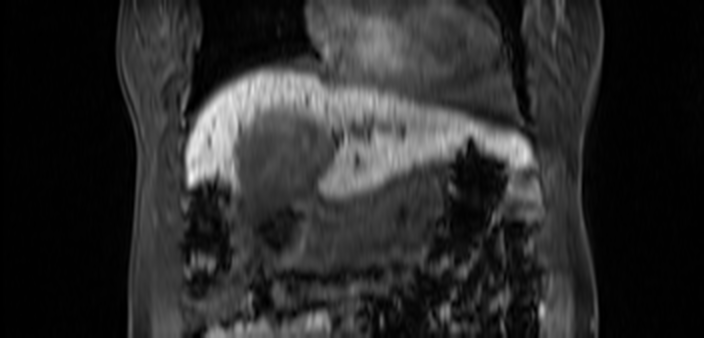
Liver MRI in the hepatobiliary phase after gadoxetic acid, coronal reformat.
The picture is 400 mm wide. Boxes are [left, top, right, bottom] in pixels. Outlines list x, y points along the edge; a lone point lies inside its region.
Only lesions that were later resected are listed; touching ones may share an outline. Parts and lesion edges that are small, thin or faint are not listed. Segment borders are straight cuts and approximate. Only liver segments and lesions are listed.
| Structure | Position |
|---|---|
| segment 2 | outline 344,85 373,85 375,90 392,90 395,95 416,100 419,106 442,106 445,111 460,111 471,120 338,120 |
| segment 3 | outline 338,121 482,121 485,127 520,132 533,162 515,163 465,136 447,157 401,168 372,189 324,194 320,180 344,141 344,133 336,130 |
| segment 4 | outline 261,69 314,74 321,85 341,90 329,133 337,138 333,162 297,186 298,200 243,200 228,194 230,186 218,173 216,143 240,130 240,80 |
| segment 5 | outline 199,121 239,121 239,130 231,131 222,142 215,143 215,162 219,167 212,179 185,179 188,172 186,149 |
| segment 8 | outline 237,79 239,80 239,120 200,120 202,112 218,91 222,90 224,85 234,85 |
| hepatic lesion | outline 255,100 308,100 323,117 329,135 337,138 333,162 308,184 297,186 300,200 245,200 242,194 228,194 234,178 230,149 236,128 246,127 254,120 252,107; lying in segment 4; measuring 70 mm on this slice; hypointense to the surrounding liver |